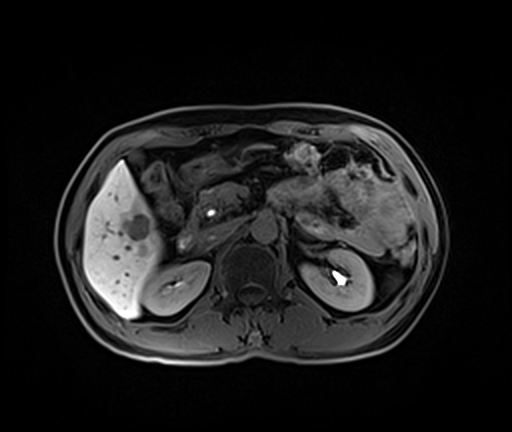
Liver MRI in the hepatobiliary phase after gadoxetic acid, axial slice.
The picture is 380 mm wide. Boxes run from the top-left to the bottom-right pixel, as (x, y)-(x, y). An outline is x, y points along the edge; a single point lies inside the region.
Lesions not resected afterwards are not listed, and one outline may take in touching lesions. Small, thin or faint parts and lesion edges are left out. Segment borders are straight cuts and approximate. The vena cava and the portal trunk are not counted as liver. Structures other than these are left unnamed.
The liver is seen at outline (120, 160) (123, 160) (133, 185) (151, 216) (153, 229) (157, 234) (157, 259) (139, 290) (139, 311) (135, 317) (122, 317) (94, 289) (84, 269) (84, 234) (88, 210) (102, 189) (108, 174). Right paraspinal musculature: outline (206, 312) (219, 314) (226, 326) (232, 318) (245, 320) (249, 326) (247, 335) (242, 337) (237, 334) (237, 341) (241, 342) (241, 345) (217, 349) (166, 349) (154, 347) (142, 339) (146, 334) (185, 332) (198, 316). Left paraspinal musculature: outline (294, 306) (311, 310) (328, 326) (371, 326) (375, 329) (367, 339) (349, 347) (274, 345) (270, 336) (260, 329) (260, 318) (277, 316) (283, 324) (286, 310). The hepatic lesion lies at outline (136, 214) (143, 214) (149, 220) (149, 233) (141, 241) (130, 239) (124, 231) (124, 224), in Couinaud segment V, measuring 21 mm on this slice, darker than the surrounding parenchyma.